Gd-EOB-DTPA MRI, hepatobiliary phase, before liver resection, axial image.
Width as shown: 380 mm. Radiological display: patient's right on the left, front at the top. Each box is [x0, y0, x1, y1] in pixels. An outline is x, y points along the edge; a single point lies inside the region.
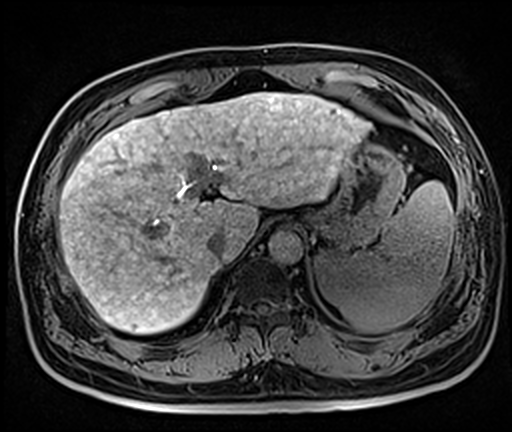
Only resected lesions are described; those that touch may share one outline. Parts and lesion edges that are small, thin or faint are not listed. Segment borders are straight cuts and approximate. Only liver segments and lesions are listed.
Segment I: outline 216,200 241,202 257,210 255,231 233,259 224,257 224,234 219,231 210,233 198,217 198,208 204,202. Segment II lies at [176, 92, 369, 207]. Segment IV lies at outline 168,110 177,112 193,160 187,168 183,185 173,198 173,203 179,206 186,200 195,202 197,213 76,169 92,146 108,132 132,120 147,118. Segment VII is seen at outline 198,248 207,248 219,264 207,280 199,305 181,323 149,333 126,331 108,323 84,295 70,271 84,266 97,266 146,256 165,256. Segment VIII: outline 74,170 81,170 197,214 211,234 207,240 207,247 165,255 118,259 70,269 62,247 60,202 64,186.
No lesion that was later resected is cut by this slice.